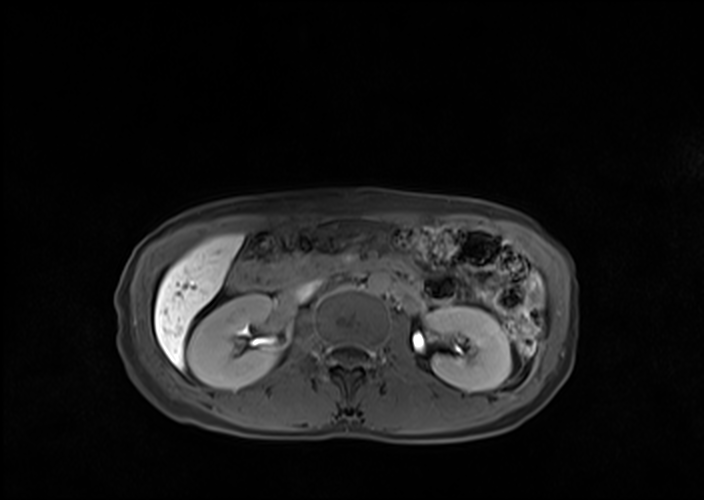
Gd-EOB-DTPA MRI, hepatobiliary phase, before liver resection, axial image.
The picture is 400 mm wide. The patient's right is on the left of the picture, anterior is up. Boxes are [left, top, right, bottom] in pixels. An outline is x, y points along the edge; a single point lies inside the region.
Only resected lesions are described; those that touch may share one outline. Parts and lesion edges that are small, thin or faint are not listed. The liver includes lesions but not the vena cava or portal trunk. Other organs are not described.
The liver is seen at outline 218,236 243,236 243,243 237,248 219,291 189,320 183,338 183,367 176,367 164,353 156,335 158,290 172,266 200,244. The right paraspinal muscle group (erector spinae) lies at [212, 374, 339, 425]. The left paraspinal muscle group (erector spinae) is seen at [354, 378, 487, 431].
No lesion that was later resected is cut by this slice.